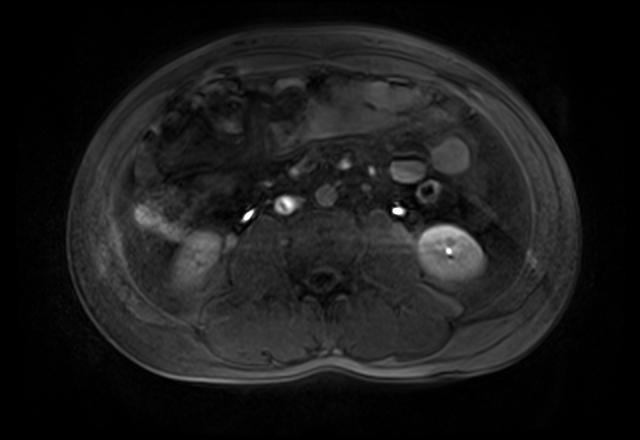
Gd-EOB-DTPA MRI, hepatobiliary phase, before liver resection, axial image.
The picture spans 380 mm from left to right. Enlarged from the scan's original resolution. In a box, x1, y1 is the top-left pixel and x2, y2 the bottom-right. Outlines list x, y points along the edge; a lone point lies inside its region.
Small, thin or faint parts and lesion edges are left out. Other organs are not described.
The right paraspinal muscle group (erector spinae) lies at x1=210 y1=306 x2=315 y2=367. Left paraspinal muscle group (erector spinae): x1=334 y1=304 x2=449 y2=361.